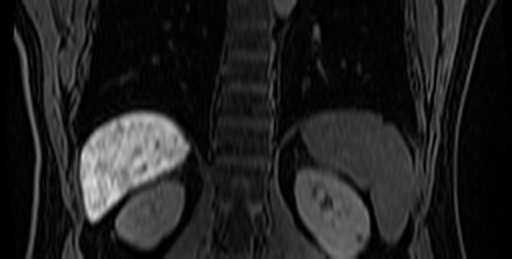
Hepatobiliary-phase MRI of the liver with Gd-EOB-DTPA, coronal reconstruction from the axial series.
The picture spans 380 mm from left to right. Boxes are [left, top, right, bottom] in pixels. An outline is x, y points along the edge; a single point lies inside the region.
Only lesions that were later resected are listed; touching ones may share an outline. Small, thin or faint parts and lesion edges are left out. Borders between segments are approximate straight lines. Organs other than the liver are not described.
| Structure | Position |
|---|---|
| segment VI | outline 83,149 185,150 185,156 166,173 159,173 150,181 143,181 133,189 127,189 100,218 91,222 84,205 80,176 |
| segment VII | [84, 113, 185, 149] |